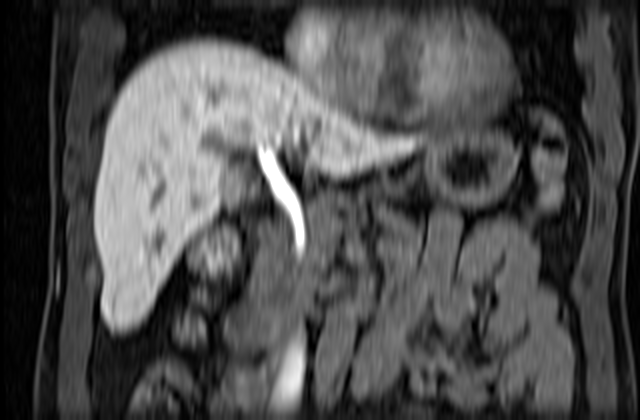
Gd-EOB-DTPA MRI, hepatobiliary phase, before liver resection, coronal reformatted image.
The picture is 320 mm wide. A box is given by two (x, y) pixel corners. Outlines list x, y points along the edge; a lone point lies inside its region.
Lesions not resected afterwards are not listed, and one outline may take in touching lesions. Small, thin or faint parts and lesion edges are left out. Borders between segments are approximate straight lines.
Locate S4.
Outline (254, 56) (264, 56) (280, 70) (293, 91) (308, 91) (317, 99) (311, 131) (290, 153) (253, 153) (248, 146) (246, 120) (254, 113) (246, 110) (242, 99) (252, 96).
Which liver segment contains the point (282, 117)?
S4.
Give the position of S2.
Outline (317, 104) (336, 105) (341, 119) (354, 119) (357, 126) (370, 126) (373, 133) (422, 133) (423, 138) (413, 141) (412, 153) (308, 154) (298, 141) (306, 140) (312, 131).
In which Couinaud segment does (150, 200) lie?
S5.
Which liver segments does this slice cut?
S2, S3, S4, S5 and S8.